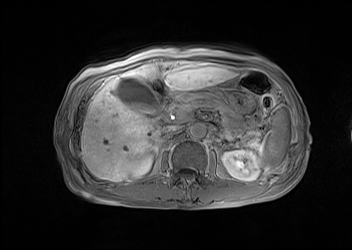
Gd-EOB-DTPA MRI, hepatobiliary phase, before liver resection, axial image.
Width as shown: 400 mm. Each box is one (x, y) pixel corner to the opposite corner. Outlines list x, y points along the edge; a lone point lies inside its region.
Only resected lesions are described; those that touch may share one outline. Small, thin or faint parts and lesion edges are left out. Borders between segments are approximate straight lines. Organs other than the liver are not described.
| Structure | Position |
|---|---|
| segment III (left lateral section, inferior) | (206, 76) |
| segment IV (left medial section) | (148, 71) |
| segment V (right anterior section, inferior) | (108, 121) |
| segment VI (right posterior section, inferior) | (110, 162) |